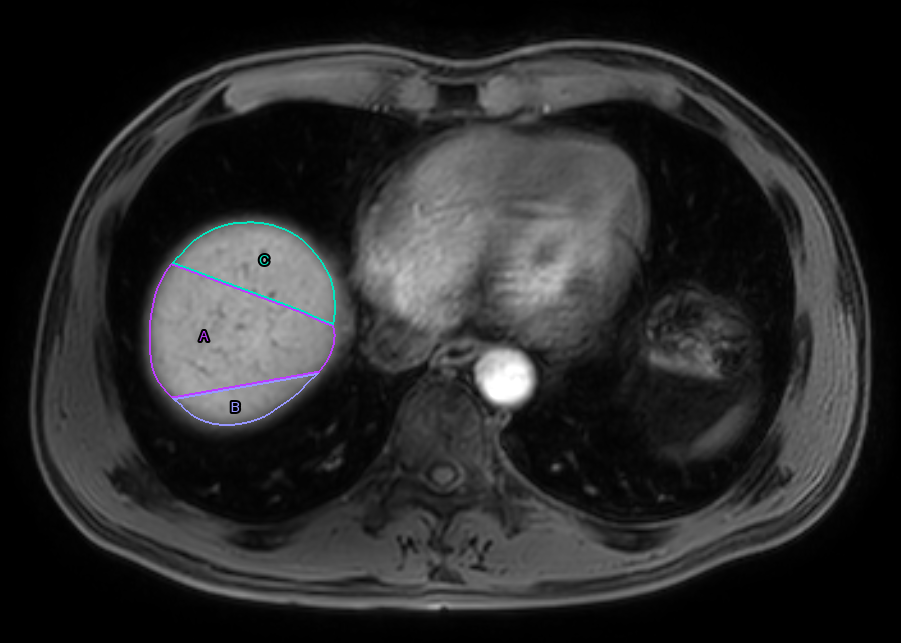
Liver MRI in the hepatobiliary phase after gadoxetic acid, axial image, with lettered outlines.
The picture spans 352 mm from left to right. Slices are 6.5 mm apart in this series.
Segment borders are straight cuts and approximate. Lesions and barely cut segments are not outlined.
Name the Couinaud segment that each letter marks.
A: Couinaud segment VIII
B: Couinaud segment VII
C: Couinaud segment IV